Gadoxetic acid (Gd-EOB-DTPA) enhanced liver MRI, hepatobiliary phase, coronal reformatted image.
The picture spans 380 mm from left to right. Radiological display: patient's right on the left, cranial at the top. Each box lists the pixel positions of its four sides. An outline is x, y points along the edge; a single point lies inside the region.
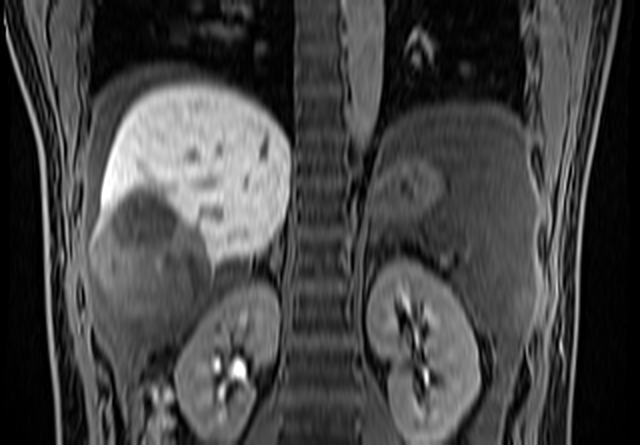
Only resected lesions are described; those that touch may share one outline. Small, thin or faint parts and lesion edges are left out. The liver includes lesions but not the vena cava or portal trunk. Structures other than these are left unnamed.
The liver is seen at outline (177, 81) (210, 81) (267, 112) (287, 142) (289, 190) (285, 211) (258, 252) (221, 257) (215, 264) (211, 291) (203, 299) (209, 307) (197, 307) (190, 318) (172, 318) (170, 323) (101, 323) (100, 319) (110, 317) (110, 309) (106, 289) (97, 287) (92, 276) (90, 239) (102, 211) (102, 188) (114, 142) (137, 101). The spleen lies at outline (457, 187) (496, 187) (505, 203) (497, 241) (511, 254) (509, 291) (501, 307) (489, 309) (490, 328) (478, 327) (452, 276) (462, 254) (448, 251) (452, 242) (437, 242) (434, 252) (426, 246) (432, 231) (426, 218). The focal liver lesion occupies outline (141, 177) (174, 187) (167, 200) (201, 228) (211, 264) (211, 291) (203, 299) (209, 307) (170, 323) (101, 323) (110, 317) (108, 289) (92, 276) (90, 239) (100, 213), 91 mm across on this slice, darker than the surrounding parenchyma.